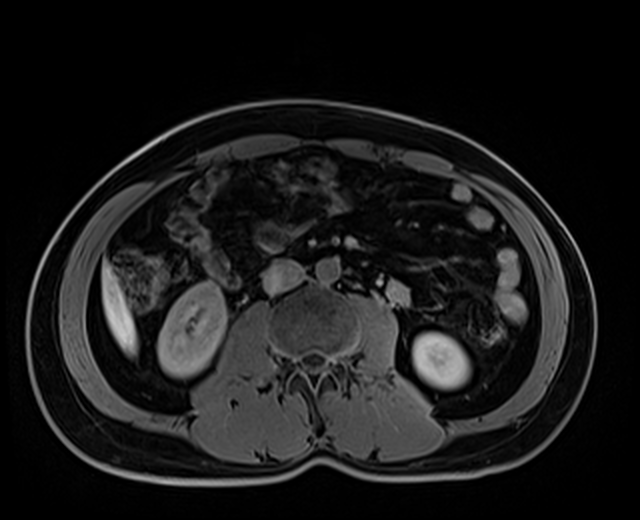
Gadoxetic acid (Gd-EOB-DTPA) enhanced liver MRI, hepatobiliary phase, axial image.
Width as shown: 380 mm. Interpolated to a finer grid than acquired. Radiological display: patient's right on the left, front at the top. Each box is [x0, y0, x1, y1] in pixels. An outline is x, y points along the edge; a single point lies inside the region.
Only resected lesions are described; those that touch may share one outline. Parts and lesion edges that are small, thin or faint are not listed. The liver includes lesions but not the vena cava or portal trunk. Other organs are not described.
Liver: outline 104,266 111,270 117,282 123,305 131,318 133,331 135,332 135,347 133,349 122,347 108,321 108,314 104,305 104,294 102,293 102,268. Right paraspinal muscle group: [192, 392, 305, 463]. Left paraspinal muscle group: [318, 384, 443, 461].
This slice passes through no resected lesion.